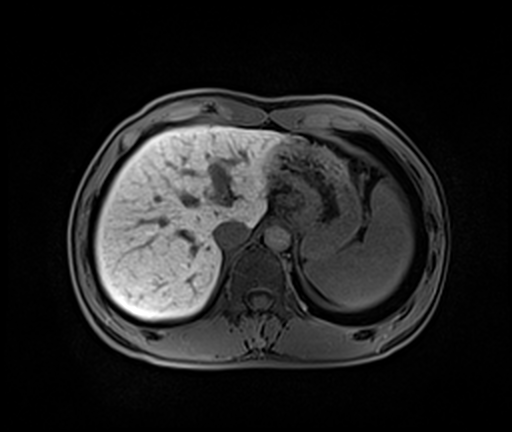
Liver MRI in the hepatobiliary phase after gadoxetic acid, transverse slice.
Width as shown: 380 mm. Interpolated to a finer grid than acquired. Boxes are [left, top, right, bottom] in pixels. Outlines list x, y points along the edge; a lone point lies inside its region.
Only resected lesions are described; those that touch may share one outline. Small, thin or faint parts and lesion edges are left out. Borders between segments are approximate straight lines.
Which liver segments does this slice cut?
Segments I, III, IV, VII and VIII.
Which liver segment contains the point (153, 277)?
Segment VII (right posterior section, superior).
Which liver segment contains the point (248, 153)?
Segment III (left lateral section, inferior).
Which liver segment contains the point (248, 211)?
Segment I (caudate lobe).